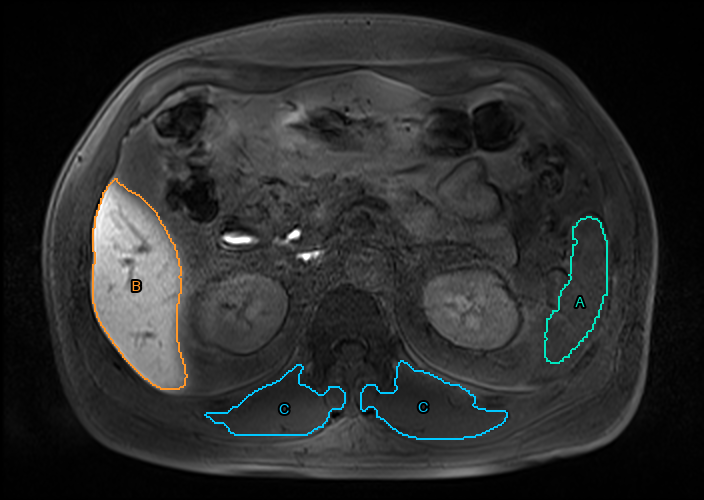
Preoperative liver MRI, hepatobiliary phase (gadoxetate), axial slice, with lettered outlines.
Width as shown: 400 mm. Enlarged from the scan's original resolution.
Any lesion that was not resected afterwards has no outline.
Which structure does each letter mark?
A: spleen
B: liver
C: back muscle group (paraspinal)